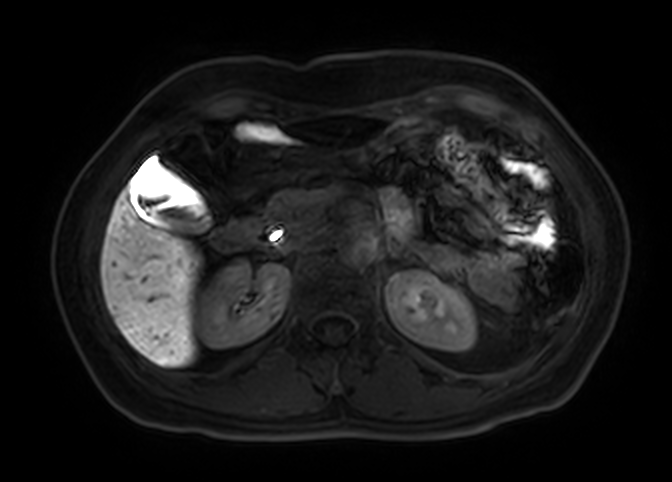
Gd-EOB-DTPA MRI, hepatobiliary phase, before liver resection, axial image.
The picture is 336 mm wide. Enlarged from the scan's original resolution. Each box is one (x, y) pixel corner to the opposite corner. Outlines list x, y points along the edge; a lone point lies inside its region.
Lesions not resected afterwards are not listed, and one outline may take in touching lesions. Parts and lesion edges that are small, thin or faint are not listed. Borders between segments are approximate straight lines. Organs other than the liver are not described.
Couinaud segment III occupies outline 244,124 257,124 258,126 275,128 287,138 287,141 264,141 263,139 256,139 255,137 244,137 240,135 238,131 238,128. Couinaud segment V occupies outline 120,192 125,194 127,203 142,222 172,238 183,240 199,256 199,269 195,275 127,279 102,277 106,230 110,212. Couinaud segment VI: outline 174,276 193,276 189,278 187,294 191,355 185,363 164,365 136,349 122,333 110,311 104,280.